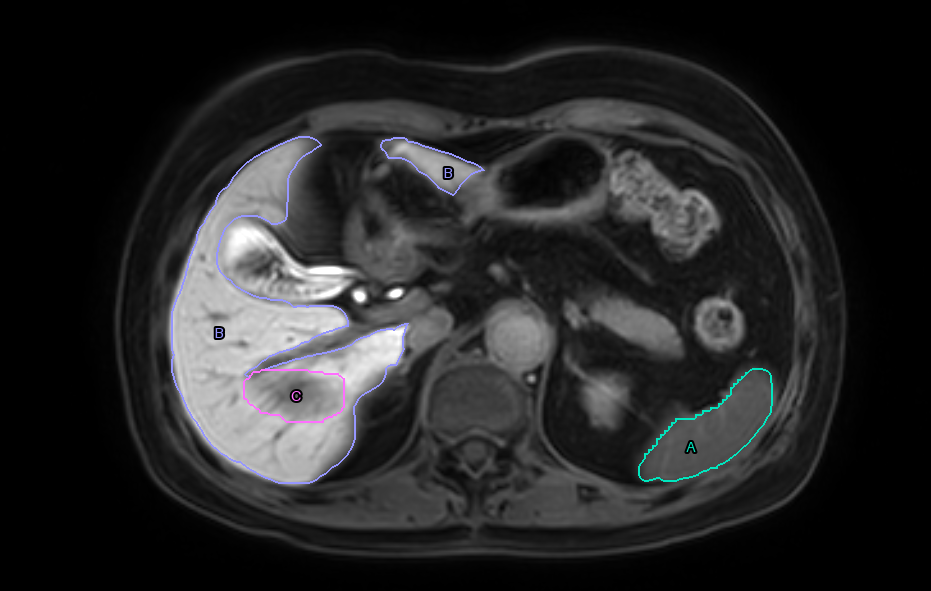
Gd-EOB-DTPA MRI, hepatobiliary phase, before liver resection, transverse slice, with regions outlined and lettered.
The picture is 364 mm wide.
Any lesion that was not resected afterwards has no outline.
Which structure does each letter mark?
A: spleen
B: liver
C: focal liver lesion (later resected)